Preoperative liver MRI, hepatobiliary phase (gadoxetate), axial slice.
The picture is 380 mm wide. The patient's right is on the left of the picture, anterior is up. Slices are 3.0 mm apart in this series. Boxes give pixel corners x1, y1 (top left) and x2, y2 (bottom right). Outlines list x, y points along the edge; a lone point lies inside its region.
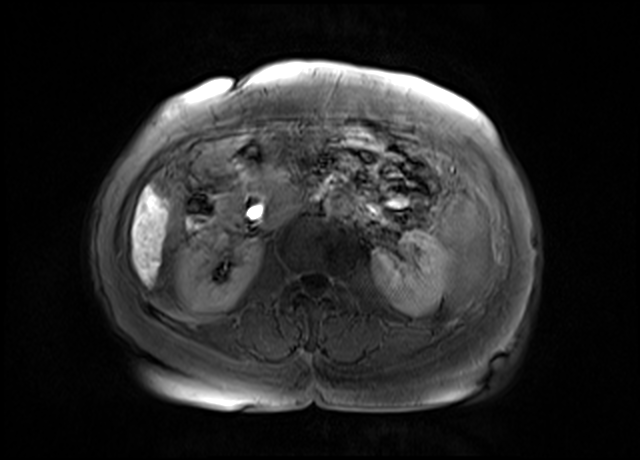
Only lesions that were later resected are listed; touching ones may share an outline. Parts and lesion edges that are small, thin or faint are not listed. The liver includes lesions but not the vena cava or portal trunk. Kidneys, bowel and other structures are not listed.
{"liver": "outline 144,188 149,188 161,200 165,214 157,269 149,281 140,275 134,261 134,226", "spleen": "outline 464,196 475,204 485,220 487,267 477,295 457,313 444,317 454,279 452,212", "right paraspinal musculature": "outline 254,306 261,306 264,316 285,318 299,330 299,347 285,359 262,361 253,355 228,355 210,345 192,327 198,322 237,324 244,312", "left paraspinal musculature": "(387, 350)"}